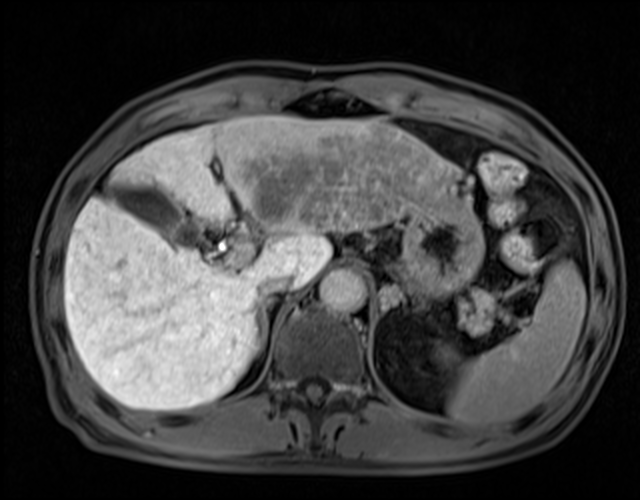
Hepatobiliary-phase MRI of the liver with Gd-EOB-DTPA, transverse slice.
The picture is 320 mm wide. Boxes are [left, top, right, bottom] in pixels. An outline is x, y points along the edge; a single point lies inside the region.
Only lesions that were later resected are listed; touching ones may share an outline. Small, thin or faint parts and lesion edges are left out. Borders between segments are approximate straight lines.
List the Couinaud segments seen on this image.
Couinaud segments I, III, IV, V and VI.
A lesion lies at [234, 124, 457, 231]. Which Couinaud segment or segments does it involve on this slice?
Couinaud segment III.
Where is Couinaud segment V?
[64, 196, 259, 299].
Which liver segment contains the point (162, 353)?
Couinaud segment VI.
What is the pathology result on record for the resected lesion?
Hepatocellular carcinoma.